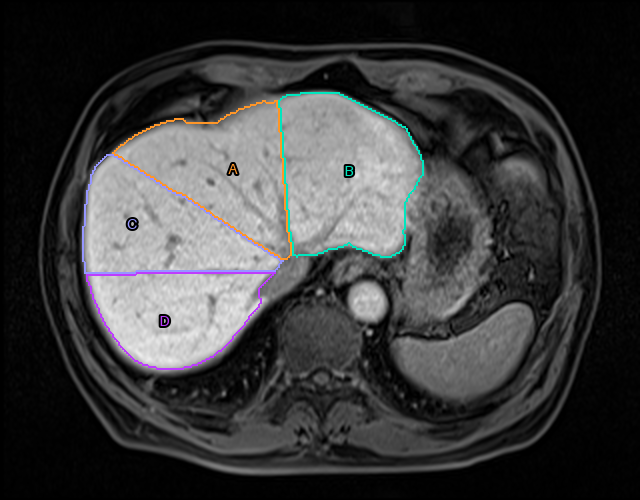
Liver MRI in the hepatobiliary phase after gadoxetic acid, axial slice, with lettered outlines.
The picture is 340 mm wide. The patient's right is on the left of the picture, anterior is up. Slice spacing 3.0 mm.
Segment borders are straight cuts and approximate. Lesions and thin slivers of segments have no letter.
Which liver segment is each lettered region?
A: Couinaud segment IV
B: Couinaud segment II
C: Couinaud segment VIII
D: Couinaud segment VII